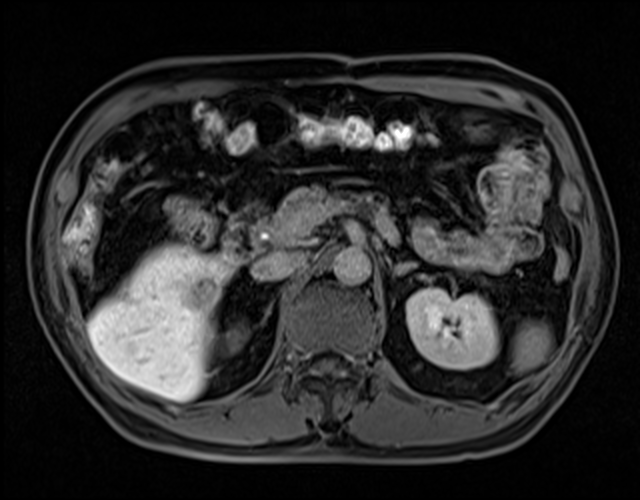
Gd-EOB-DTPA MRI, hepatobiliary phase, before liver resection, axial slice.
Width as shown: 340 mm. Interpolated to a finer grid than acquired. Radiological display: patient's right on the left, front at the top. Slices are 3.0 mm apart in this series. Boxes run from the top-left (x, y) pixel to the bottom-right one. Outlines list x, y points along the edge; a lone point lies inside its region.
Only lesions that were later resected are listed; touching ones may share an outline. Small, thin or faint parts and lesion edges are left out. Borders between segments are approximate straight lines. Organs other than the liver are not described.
Segment V occupies outline 166,242 189,244 200,252 219,256 227,266 227,273 124,279 154,246. Segment VI is seen at outline 208,274 225,274 229,283 213,310 217,327 207,346 209,383 201,395 191,401 170,401 126,381 110,369 94,349 86,321 90,306 102,294 113,290 122,280. Focal liver lesion 1 is seen at outline 132,340 139,346 139,351 133,357 130,357 126,353 126,350 124,348, lying in segment VI, 9 mm across on this slice. Focal liver lesion 2: outline 208,274 219,284 219,293 203,313 190,313 180,303 180,294 194,278, lying in segment VI, longest diameter 24 mm here, hypointense relative to the liver.